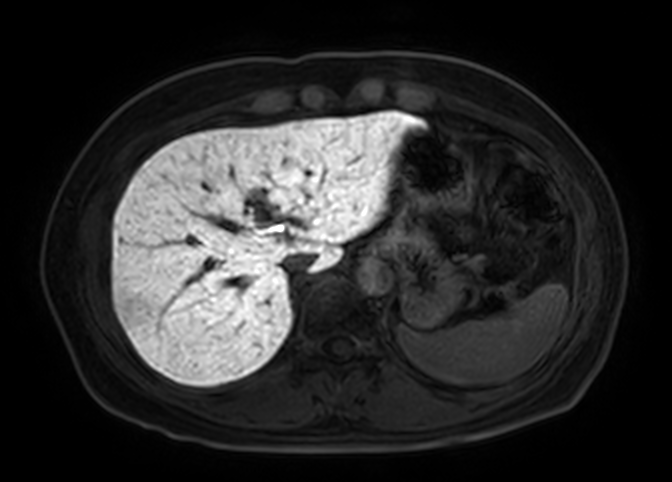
Preoperative liver MRI, hepatobiliary phase (gadoxetate), axial image.
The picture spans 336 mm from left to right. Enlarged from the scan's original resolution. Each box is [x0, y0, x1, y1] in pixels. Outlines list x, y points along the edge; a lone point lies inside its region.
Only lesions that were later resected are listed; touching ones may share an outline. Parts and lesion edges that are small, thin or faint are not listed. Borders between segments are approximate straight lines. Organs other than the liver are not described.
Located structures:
- Segment I: outline 294,240 309,240 310,242 337,244 343,248 343,255 339,258 339,261 334,263 331,267 316,271 315,273 310,273 308,268 314,263 313,255 309,253 284,253 282,249 282,246
- Segment II: outline 380,112 411,114 429,124 427,129 410,125 397,142 385,213 371,227 339,245 298,239 290,229 292,218 282,207 262,128
- Segment IV: outline 228,128 263,130 283,211 266,197 264,189 245,200 245,213 258,230 273,239 132,183 136,172 164,146 192,134
- Segment VII: outline 276,266 287,282 289,329 265,363 229,381 194,385 158,371 140,355 116,311 122,306
- Segment VIII: outline 130,182 275,240 285,255 269,269 116,307 112,289 112,226